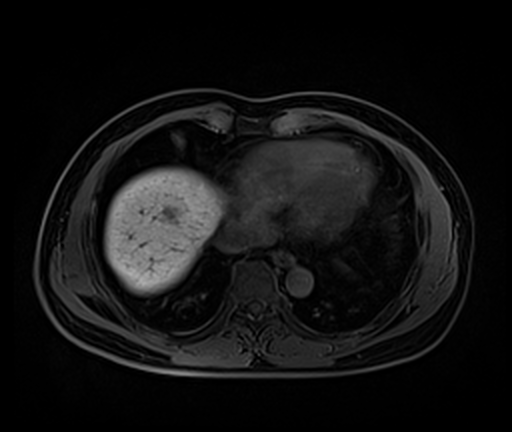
Liver MRI in the hepatobiliary phase after gadoxetic acid, transverse slice.
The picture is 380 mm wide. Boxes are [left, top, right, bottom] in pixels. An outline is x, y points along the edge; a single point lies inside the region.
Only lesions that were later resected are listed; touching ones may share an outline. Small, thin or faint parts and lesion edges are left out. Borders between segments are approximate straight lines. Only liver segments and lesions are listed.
Segment II (left lateral section, superior): outline 194,174 205,180 217,192 221,202 219,219 216,219. Segment IV (left medial section) lies at outline 166,168 193,172 217,220 213,229 183,213 124,189 124,186 138,176. Segment VII (right posterior section, superior) occupies outline 192,248 199,249 185,273 171,285 157,291 140,293 130,289 112,267. Segment VIII (right anterior section, superior) is seen at outline 122,188 183,214 213,231 199,247 112,265 106,255 106,222 112,202. The hepatic lesion lies at outline 166,206 173,206 175,208 175,215 173,217 168,217 164,213 164,208, in segment VIII, partly also segment IV, longest diameter 10 mm here, hypointense to the surrounding liver.